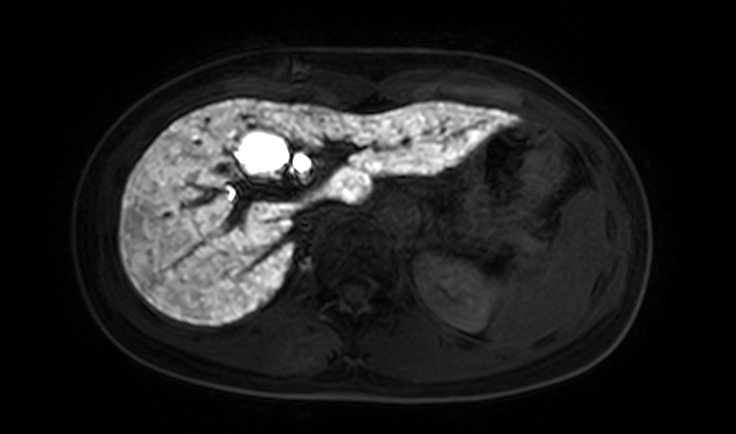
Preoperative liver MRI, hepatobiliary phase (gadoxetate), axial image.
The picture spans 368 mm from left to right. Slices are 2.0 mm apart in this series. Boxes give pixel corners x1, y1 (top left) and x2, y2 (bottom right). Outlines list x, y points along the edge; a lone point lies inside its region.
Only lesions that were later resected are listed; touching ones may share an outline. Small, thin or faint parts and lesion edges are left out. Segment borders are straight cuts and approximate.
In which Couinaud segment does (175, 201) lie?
S5.
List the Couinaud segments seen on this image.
S1, S3, S4, S5 and S6.
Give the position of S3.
x1=314 y1=102 x2=519 y2=175.